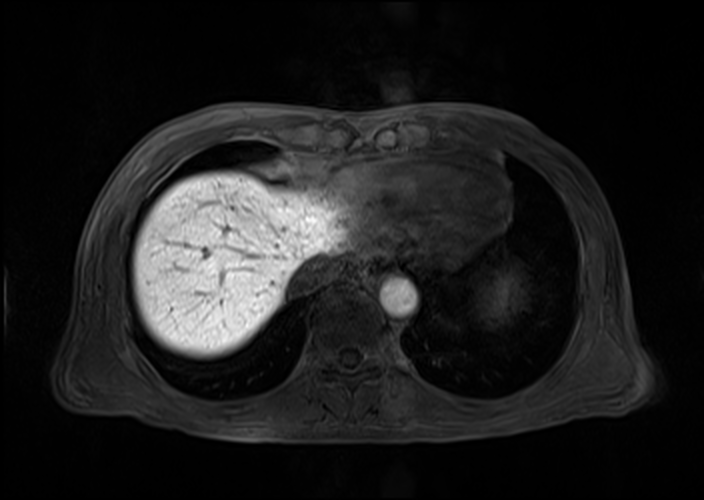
Preoperative liver MRI, hepatobiliary phase (gadoxetate), transverse slice.
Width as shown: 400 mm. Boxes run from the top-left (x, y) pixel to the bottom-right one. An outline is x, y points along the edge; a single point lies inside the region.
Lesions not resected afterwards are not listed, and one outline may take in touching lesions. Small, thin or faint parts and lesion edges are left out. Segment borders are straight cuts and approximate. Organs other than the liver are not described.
On this slice:
- Segment II: (327, 224)
- Segment IV: (280, 216)
- Segment VII: (194, 322)
- Segment VIII: (188, 242)